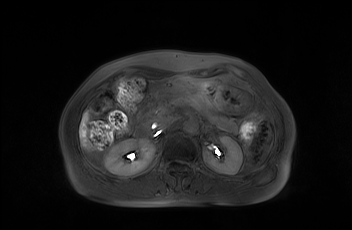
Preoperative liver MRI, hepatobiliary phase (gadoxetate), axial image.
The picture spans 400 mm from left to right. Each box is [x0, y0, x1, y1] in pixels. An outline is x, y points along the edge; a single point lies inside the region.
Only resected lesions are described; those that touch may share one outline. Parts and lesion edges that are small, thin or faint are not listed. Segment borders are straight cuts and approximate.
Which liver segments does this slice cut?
Segment VI.
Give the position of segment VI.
(82, 128).